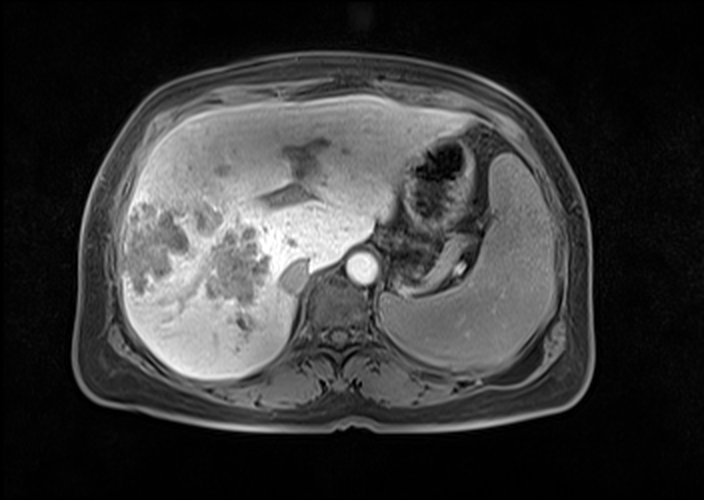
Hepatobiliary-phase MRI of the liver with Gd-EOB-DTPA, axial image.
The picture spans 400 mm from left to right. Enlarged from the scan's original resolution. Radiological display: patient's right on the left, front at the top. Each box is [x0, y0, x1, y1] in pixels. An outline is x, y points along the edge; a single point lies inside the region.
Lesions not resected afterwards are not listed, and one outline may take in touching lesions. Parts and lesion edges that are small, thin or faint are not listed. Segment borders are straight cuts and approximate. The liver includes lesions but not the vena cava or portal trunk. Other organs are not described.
The liver occupies outline 338,94 393,96 457,110 471,121 413,158 397,190 391,221 374,221 365,241 319,271 308,273 307,259 294,259 285,268 279,283 295,307 289,333 269,363 237,379 190,379 172,369 132,331 120,277 126,210 154,146 202,110 262,98 311,100. The spleen lies at outline 500,158 513,158 523,168 549,218 547,303 533,327 495,361 436,361 390,331 382,315 384,304 392,296 406,300 449,296 465,288 480,271 492,230 498,225 490,174. Hepatic lesion 1 occupies outline 138,202 147,202 156,210 167,210 179,218 187,226 189,253 175,260 167,277 146,277 145,289 134,295 132,274 124,271 122,262 130,235 128,212, in Couinaud segment VIII, 54 mm across on this slice, darker than the surrounding parenchyma. Hepatic lesion 2 is seen at outline 236,222 255,228 259,245 271,256 271,263 255,293 239,305 216,301 204,289 206,250 216,232, in Couinaud segment VIII with extension into Couinaud segment VII, 48 mm across on this slice.